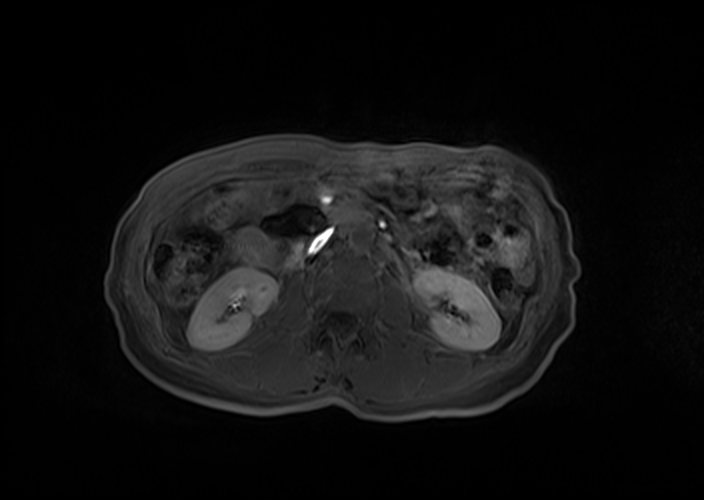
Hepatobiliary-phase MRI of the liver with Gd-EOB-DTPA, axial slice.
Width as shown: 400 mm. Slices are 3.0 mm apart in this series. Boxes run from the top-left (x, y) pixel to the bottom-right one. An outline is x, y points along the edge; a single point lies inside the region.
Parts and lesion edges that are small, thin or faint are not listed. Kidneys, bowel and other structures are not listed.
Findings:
- Right back muscle group (paraspinal): (286, 365)
- Left back muscle group (paraspinal): (394, 373)